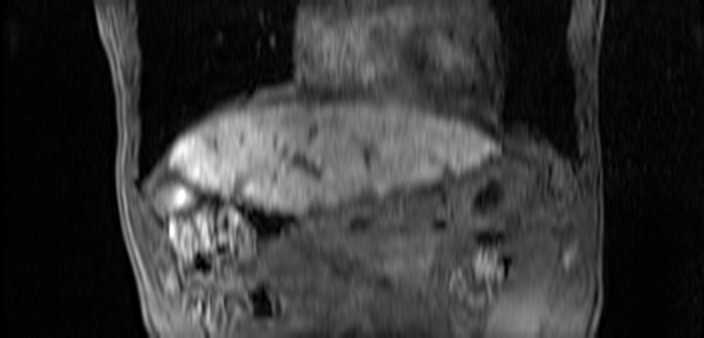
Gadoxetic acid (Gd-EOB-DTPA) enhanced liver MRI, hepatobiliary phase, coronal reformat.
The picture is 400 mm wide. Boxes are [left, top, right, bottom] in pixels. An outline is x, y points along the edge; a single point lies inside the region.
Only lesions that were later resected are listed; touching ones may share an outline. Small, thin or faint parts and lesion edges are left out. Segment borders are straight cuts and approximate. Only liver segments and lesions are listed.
{"segment 2": "outline 314,106 412,106 415,111 450,111 452,121 472,121 475,127 482,127 501,151 312,152 312,128 320,125", "segment 3": "outline 305,153 499,157 478,168 459,168 446,179 428,184 420,179 416,189 357,194 348,205 275,210 236,199 249,174 280,174 283,164", "segment 4": "outline 245,106 313,106 319,125 311,128 311,152 283,163 280,173 245,173 237,180 236,195 204,194 202,189 185,184 184,175 170,162 174,138 193,121 203,121 217,111 242,111"}
No resected lesion lies on this slice.